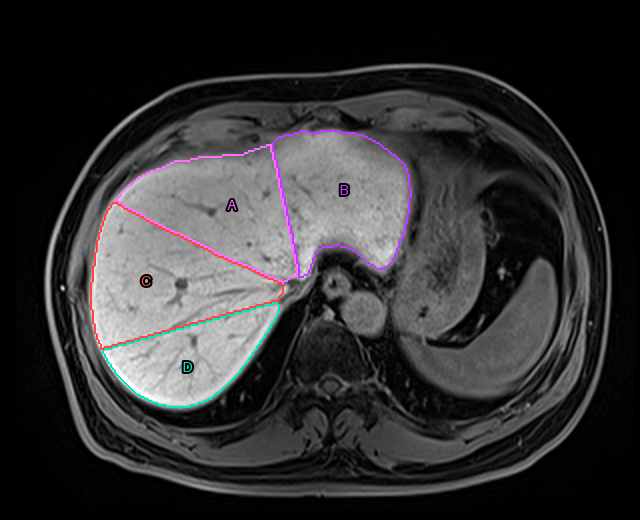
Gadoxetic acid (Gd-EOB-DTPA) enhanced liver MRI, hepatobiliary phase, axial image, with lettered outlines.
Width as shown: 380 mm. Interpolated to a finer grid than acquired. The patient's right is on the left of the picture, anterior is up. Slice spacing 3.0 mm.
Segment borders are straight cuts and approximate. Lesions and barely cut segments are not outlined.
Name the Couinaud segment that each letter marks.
A: segment IV (left medial section)
B: segment II (left lateral section, superior)
C: segment VIII (right anterior section, superior)
D: segment VII (right posterior section, superior)